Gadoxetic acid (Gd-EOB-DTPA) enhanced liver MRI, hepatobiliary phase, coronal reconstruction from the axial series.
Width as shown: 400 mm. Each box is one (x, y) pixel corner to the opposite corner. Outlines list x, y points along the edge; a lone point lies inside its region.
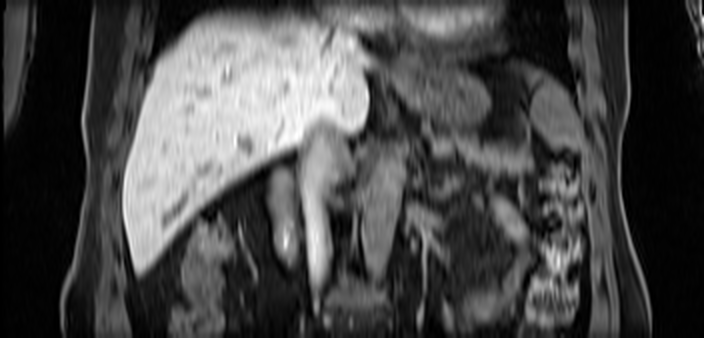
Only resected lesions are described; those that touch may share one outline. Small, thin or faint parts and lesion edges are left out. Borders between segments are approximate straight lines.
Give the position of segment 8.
(134, 11) to (323, 142).
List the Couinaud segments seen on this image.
Segments 1, 4, 5, 6 and 8.
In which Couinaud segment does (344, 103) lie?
Segment 1.
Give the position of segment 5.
Outline 133,142 293,146 275,157 265,157 238,179 230,179 180,226 153,226 141,239 153,260 145,269 134,268 122,209 124,170.